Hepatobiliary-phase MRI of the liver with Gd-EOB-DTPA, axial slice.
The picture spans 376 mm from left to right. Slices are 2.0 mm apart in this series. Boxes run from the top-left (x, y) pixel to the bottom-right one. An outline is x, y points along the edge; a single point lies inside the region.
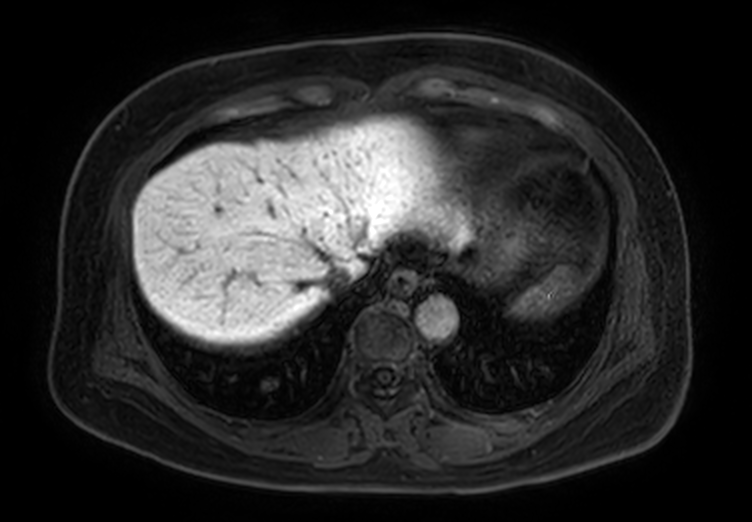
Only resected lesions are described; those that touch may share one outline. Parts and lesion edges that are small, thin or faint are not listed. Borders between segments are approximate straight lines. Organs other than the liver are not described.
Segment II is seen at (393, 180). Segment IV is seen at (300, 180). Segment VII: (244, 309). Segment VIII lies at (197, 220).
No lesion that was later resected is cut by this slice.